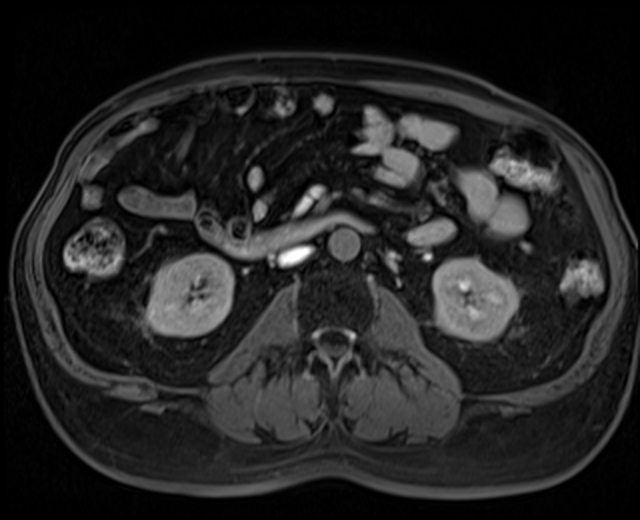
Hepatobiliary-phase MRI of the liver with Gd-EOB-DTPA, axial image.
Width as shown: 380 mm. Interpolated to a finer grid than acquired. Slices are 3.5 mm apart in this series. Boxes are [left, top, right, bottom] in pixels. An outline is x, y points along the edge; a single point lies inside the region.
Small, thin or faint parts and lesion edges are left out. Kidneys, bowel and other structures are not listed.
The right paraspinal musculature is seen at outline 308,374 315,378 321,413 307,424 307,433 299,439 284,441 273,429 260,427 255,432 259,443 240,441 220,429 206,411 206,394 214,388 233,386 238,380 256,376 281,380. The left paraspinal musculature lies at outline 360,374 370,378 391,374 398,382 419,376 428,388 455,402 457,415 451,431 443,439 430,435 421,445 397,431 379,443 358,439 356,422 344,408 350,403 348,382.